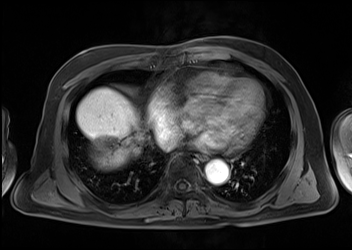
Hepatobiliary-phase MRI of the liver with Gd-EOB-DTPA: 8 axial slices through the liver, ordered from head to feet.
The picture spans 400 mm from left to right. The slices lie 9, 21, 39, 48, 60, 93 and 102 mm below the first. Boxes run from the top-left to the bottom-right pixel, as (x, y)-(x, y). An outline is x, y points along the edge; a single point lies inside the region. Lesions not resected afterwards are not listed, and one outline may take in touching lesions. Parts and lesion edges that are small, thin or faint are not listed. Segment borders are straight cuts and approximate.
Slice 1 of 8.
Shows segments IV, VII and VIII.
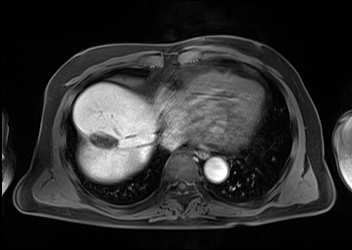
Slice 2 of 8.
Shows segments IV, VII and VIII.
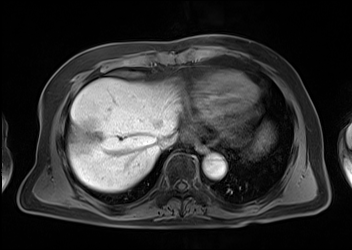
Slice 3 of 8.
Shows segments II, IV, VII and VIII.
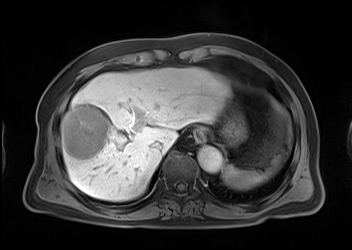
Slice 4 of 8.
Shows segments I, II, IV, VII and VIII. Focal liver lesion at (61, 108)-(107, 159), lying in segment VIII, measuring 60 mm on this slice, hypointense relative to the liver.
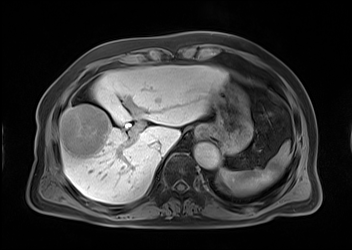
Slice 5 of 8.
Shows segments I, III, IV, VII and VIII. Focal liver lesion at (58, 107)-(107, 159), located in segment VIII, longest diameter 63 mm here, darker than the surrounding parenchyma.
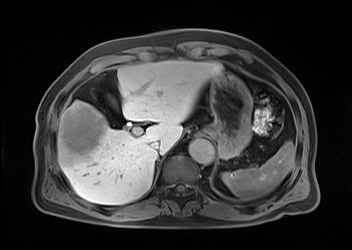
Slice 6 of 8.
Shows segments I, III, V and VI. Focal liver lesion at (57, 105)-(104, 155), in segment V, longest diameter 59 mm here, hypointense relative to the liver.
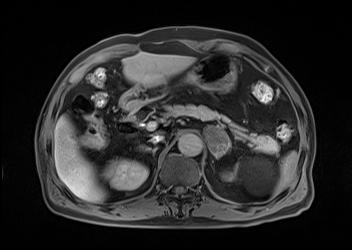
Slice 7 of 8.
Shows segments III, V and VI.
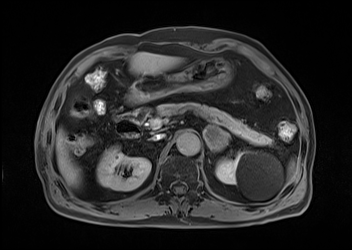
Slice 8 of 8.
Shows the liver.
Overall: focal liver lesion in segments V and VIII, up to 63 mm across; later resected. Pathology after resection: hepatocellular carcinoma.